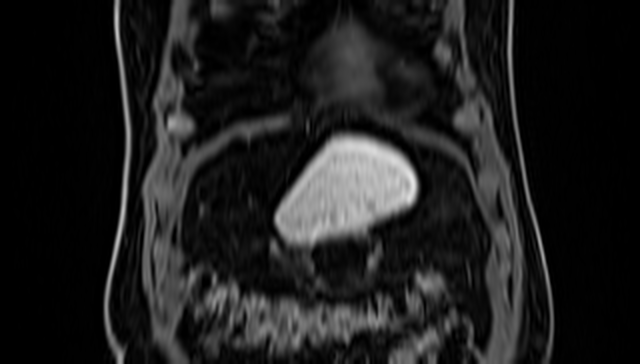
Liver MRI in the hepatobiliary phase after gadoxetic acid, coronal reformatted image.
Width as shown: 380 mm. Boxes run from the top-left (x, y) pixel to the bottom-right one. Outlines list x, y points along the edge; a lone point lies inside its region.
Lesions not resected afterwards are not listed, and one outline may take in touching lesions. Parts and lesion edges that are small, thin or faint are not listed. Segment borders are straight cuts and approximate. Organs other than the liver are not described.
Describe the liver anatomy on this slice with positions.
Segment II is seen at outline 334,137 367,137 369,142 391,147 411,168 411,176 304,176 306,168. Segment III occupies outline 303,177 414,177 415,190 406,206 399,206 389,216 377,216 360,232 316,237 314,242 287,242 276,226 276,213 284,198.
No lesion that was later resected is cut by this slice.